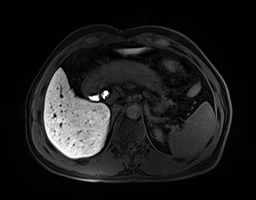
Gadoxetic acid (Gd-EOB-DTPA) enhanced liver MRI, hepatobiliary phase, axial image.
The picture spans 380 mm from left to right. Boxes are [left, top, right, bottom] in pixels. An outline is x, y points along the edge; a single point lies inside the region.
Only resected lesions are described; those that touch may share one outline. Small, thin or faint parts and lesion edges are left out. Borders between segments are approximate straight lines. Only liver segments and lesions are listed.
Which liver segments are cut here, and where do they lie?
S3 is seen at outline 133,48 143,48 143,49 135,53 123,53 119,50 122,49 132,49. S5 occupies outline 59,68 60,68 65,74 69,89 71,90 75,97 91,103 101,103 107,107 108,112 86,117 57,115 54,113 50,115 45,115 44,108 47,89 53,75. S6 lies at outline 106,113 109,113 109,116 102,145 98,151 91,155 79,157 71,157 66,155 50,140 46,132 44,121 45,116 52,115 55,117 56,115 86,118.